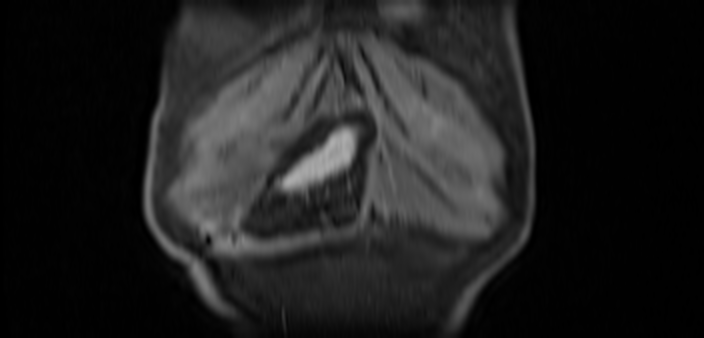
Gadoxetic acid (Gd-EOB-DTPA) enhanced liver MRI, hepatobiliary phase, coronal reformatted image.
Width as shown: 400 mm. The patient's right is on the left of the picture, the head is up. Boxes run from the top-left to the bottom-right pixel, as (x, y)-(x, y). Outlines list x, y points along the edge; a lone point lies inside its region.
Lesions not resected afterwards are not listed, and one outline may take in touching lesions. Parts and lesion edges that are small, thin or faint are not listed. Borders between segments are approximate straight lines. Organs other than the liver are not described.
Segment III occupies outline (337, 127) (357, 128) (359, 141) (351, 162) (343, 163) (338, 173) (331, 173) (320, 184) (309, 184) (306, 189) (283, 189) (280, 180) (284, 175) (313, 148) (322, 148).